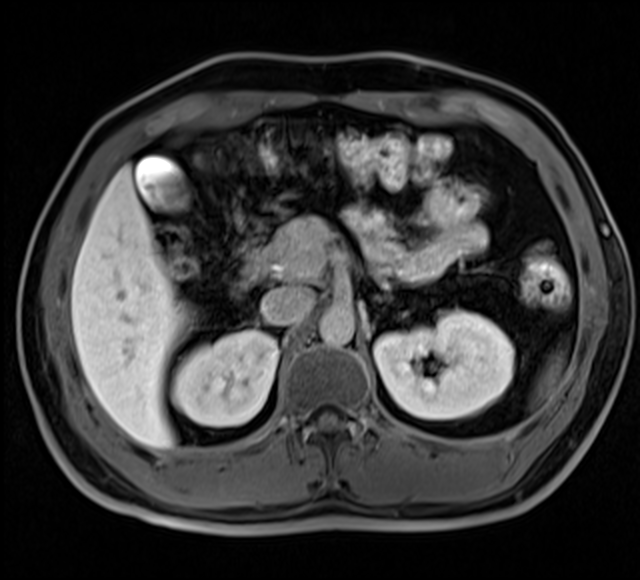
Gd-EOB-DTPA MRI, hepatobiliary phase, before liver resection, axial slice.
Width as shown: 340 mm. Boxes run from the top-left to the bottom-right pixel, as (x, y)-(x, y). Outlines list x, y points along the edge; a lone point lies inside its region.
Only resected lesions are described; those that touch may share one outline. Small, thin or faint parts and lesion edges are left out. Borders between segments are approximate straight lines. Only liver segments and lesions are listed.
Segment V is seen at (116, 265). Segment VI lies at (122, 347).
No resected lesion lies on this slice.